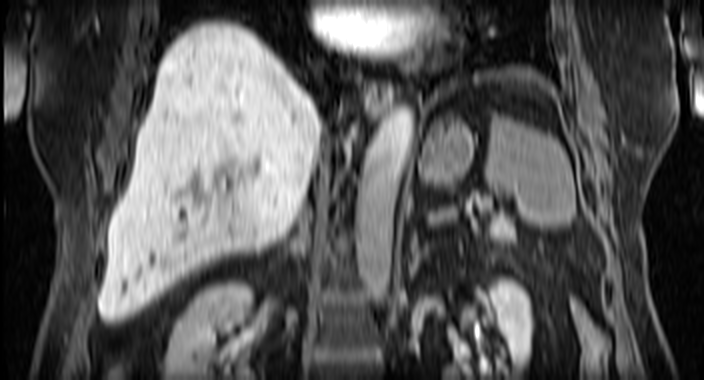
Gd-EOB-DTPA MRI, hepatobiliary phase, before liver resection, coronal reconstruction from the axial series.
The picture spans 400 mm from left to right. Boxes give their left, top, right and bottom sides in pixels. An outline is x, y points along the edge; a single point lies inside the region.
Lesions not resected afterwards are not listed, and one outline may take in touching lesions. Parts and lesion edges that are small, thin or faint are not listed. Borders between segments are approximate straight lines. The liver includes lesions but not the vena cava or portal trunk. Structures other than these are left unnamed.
The liver occupies outline (205, 21) (244, 26) (311, 96) (321, 122) (315, 156) (309, 164) (313, 172) (307, 175) (307, 188) (289, 230) (266, 252) (229, 252) (210, 268) (199, 268) (188, 279) (179, 279) (172, 289) (163, 289) (156, 300) (122, 326) (105, 326) (96, 302) (108, 257) (110, 217) (132, 178) (138, 133) (146, 125) (166, 48) (173, 37) (186, 37). The spleen occupies outline (495, 116) (512, 116) (523, 127) (532, 127) (555, 143) (571, 186) (568, 221) (563, 221) (560, 226) (533, 226) (518, 209) (516, 196) (488, 178) (490, 122).
No lesion that was later resected is cut by this slice.